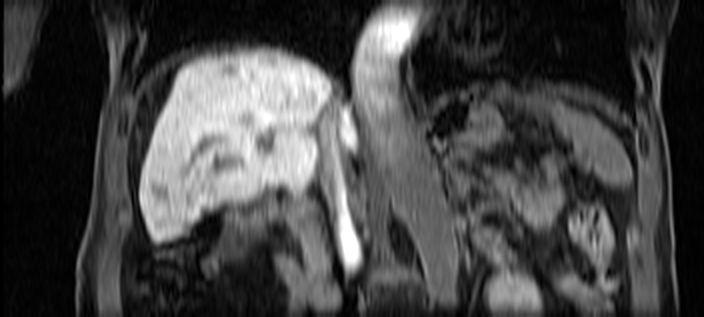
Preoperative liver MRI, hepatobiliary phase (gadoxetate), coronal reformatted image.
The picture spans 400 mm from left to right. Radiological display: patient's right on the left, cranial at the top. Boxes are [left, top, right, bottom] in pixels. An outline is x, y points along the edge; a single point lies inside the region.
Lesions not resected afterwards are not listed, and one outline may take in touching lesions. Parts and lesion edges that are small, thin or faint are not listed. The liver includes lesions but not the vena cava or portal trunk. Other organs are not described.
The liver is seen at [140, 48, 327, 242] and [338, 106, 357, 152]. Spleen: outline 567,111 578,111 581,116 594,116 601,127 606,127 613,133 623,154 625,167 629,170 622,184 605,184 598,178 588,159 582,157 580,149 574,146 572,138 567,136 564,130.